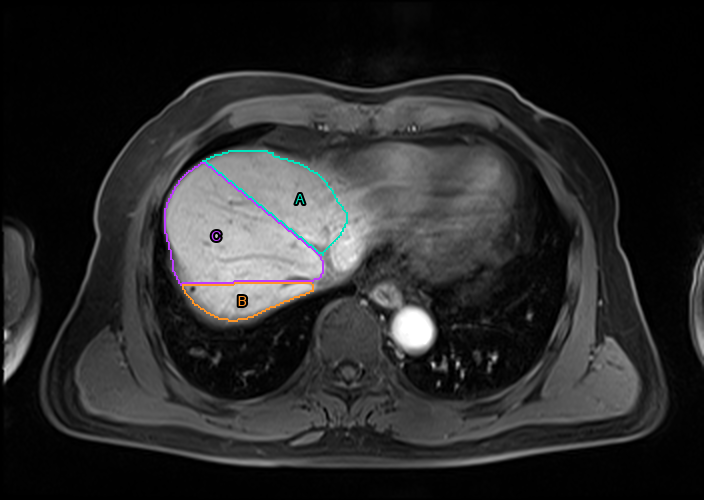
Preoperative liver MRI, hepatobiliary phase (gadoxetate), transverse slice, with lettered outlines.
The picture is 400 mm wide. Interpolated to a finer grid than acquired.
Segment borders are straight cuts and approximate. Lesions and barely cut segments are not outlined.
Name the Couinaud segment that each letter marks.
A: segment IV
B: segment VII
C: segment VIII